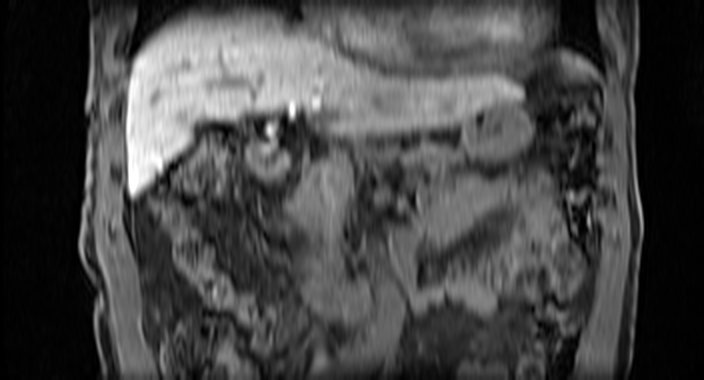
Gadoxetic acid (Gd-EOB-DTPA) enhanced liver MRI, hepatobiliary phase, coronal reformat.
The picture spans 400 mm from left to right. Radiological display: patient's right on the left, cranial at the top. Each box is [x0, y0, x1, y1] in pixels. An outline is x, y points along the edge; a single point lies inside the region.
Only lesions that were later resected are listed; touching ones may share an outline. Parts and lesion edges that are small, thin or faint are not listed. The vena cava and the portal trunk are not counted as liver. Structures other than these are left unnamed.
The liver is seen at outline 191,5 270,5 293,32 306,32 353,69 369,74 510,74 523,85 523,98 518,105 463,115 450,126 394,136 335,136 328,130 334,115 303,115 300,110 197,120 189,128 195,133 189,146 164,163 134,199 126,151 126,85 134,54 159,26.
No resected lesion lies on this slice.